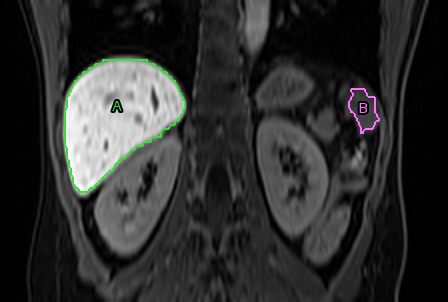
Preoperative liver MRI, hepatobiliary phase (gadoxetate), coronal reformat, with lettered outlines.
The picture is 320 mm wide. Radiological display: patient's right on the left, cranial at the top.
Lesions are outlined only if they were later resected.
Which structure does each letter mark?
A: liver
B: spleen